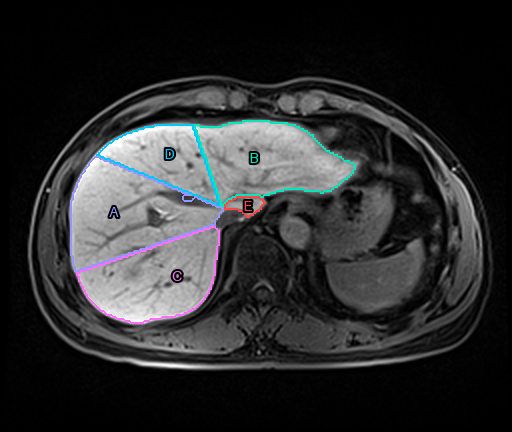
Gadoxetic acid (Gd-EOB-DTPA) enhanced liver MRI, hepatobiliary phase, axial image, with lettered outlines.
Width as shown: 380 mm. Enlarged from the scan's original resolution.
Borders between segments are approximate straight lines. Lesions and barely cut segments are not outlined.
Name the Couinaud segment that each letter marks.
A: segment 8
B: segment 2
C: segment 7
D: segment 4
E: segment 1